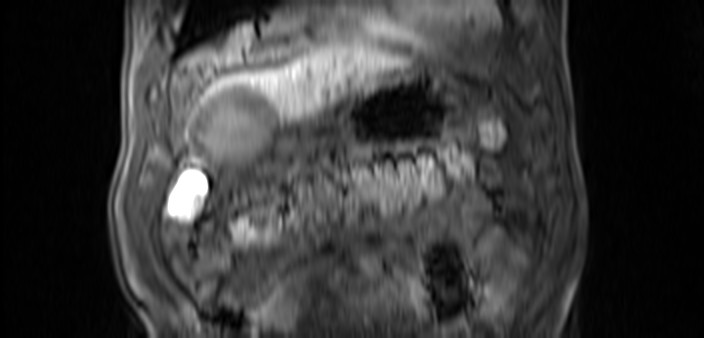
Liver MRI in the hepatobiliary phase after gadoxetic acid, coronal reformatted image.
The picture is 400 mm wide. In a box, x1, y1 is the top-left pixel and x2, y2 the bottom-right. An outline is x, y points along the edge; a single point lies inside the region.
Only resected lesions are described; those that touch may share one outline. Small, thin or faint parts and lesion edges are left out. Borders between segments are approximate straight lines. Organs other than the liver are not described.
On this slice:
- Segment II (left lateral section, superior): outline 325,42 374,42 377,48 404,53 409,61 406,68 383,73 375,83 363,83 360,89 351,89 340,99 292,99 302,83 308,53 322,48
- Segment III (left lateral section, inferior): outline 291,100 334,100 335,104 327,105 318,115 284,115
- Segment IV (left medial section): outline 303,53 307,53 303,77 285,107 283,130 272,152 263,152 256,163 209,163 206,157 192,157 186,128 217,79 225,74 280,69
- Lesion: x1=188 y1=79 x2=283 y2=163; in segment IV; measuring 58 mm on this slice; darker than the surrounding parenchyma